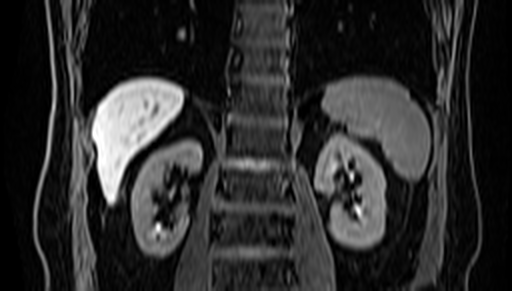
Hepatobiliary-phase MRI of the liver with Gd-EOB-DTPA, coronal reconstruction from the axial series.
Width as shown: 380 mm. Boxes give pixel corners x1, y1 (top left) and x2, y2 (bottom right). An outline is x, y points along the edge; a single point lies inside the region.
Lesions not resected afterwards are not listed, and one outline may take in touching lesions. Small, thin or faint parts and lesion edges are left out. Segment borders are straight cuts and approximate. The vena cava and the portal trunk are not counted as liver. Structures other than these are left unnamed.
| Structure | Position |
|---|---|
| liver | outline 138,77 157,77 159,81 170,81 173,85 179,86 183,99 175,116 147,144 136,149 125,162 117,192 113,200 109,201 98,172 98,146 92,136 92,130 100,102 117,85 122,85 125,81 136,81 |
| spleen | outline 350,77 392,81 406,89 423,110 429,140 423,172 416,181 398,172 380,136 350,132 346,124 324,111 324,90 |
This slice passes through no resected lesion.